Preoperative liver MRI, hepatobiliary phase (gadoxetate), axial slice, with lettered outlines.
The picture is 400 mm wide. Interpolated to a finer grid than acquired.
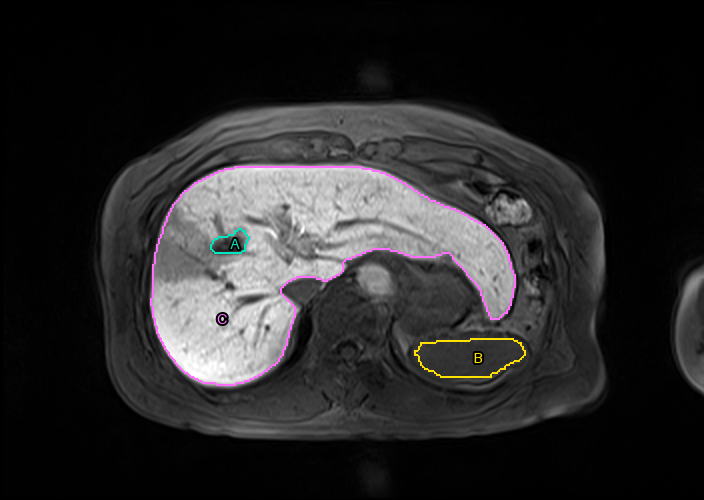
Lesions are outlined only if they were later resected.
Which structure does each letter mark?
A: lesion (later resected)
B: spleen
C: liver